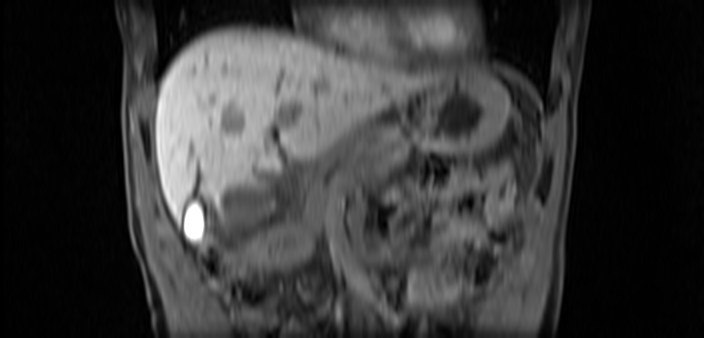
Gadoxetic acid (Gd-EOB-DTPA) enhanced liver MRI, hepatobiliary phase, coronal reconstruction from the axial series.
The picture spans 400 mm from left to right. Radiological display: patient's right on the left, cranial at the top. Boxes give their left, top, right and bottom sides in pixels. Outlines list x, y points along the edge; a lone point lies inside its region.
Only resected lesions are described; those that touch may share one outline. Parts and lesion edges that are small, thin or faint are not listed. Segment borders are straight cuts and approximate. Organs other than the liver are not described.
{"Couinaud segment II": "(344, 84)", "Couinaud segment III": "(318, 129)", "Couinaud segment IV": "(266, 71)", "Couinaud segment V": "(182, 140)", "Couinaud segment VIII": "(192, 85)", "focal liver lesion": "left=220, top=180, right=279, bottom=226; located in Couinaud segment IV; 37 mm across on this slice; hypointense to the surrounding liver"}